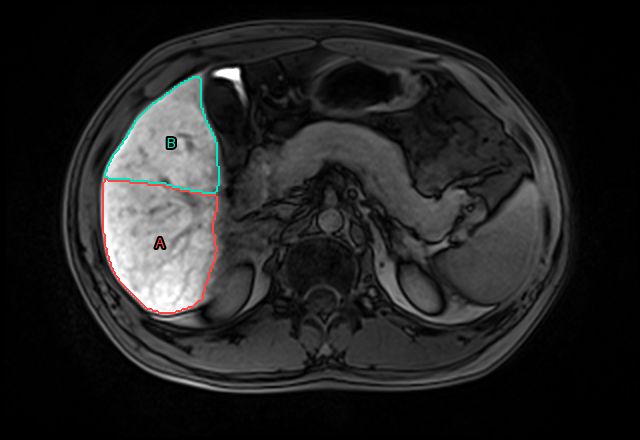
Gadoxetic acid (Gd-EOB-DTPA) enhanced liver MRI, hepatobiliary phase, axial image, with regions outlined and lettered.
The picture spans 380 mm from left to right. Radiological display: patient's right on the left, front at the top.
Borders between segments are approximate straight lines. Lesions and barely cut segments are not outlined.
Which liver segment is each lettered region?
A: segment VI
B: segment V